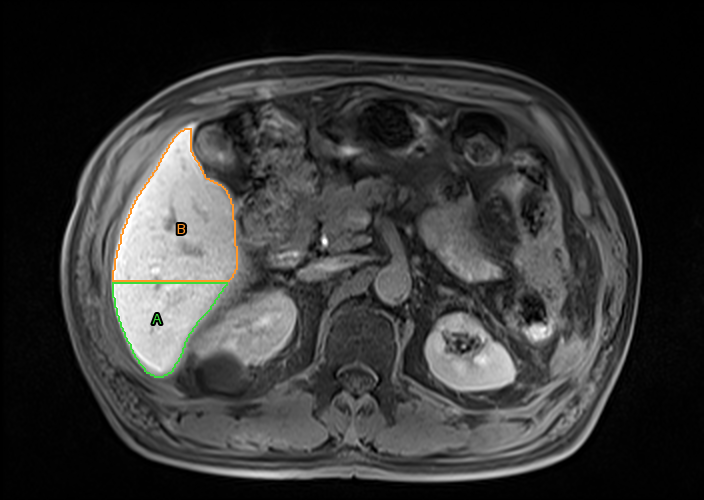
Preoperative liver MRI, hepatobiliary phase (gadoxetate), axial image, with lettered outlines.
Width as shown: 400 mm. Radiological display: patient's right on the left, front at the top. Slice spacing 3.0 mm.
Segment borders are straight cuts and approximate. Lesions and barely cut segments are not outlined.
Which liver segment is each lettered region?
A: segment VI (right posterior section, inferior)
B: segment V (right anterior section, inferior)